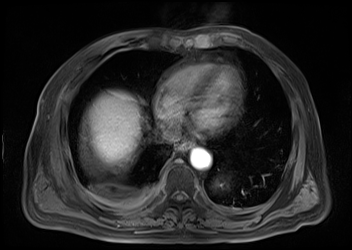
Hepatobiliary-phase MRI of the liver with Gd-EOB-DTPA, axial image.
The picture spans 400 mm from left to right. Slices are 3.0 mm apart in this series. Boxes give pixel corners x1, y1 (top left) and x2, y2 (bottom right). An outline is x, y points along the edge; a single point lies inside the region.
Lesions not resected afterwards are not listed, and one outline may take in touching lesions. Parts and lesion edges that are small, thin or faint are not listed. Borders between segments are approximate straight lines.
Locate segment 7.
x1=91 y1=141 x2=135 y2=165.
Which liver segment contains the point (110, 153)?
Segment 7.
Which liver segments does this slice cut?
Segments 4, 7 and 8.